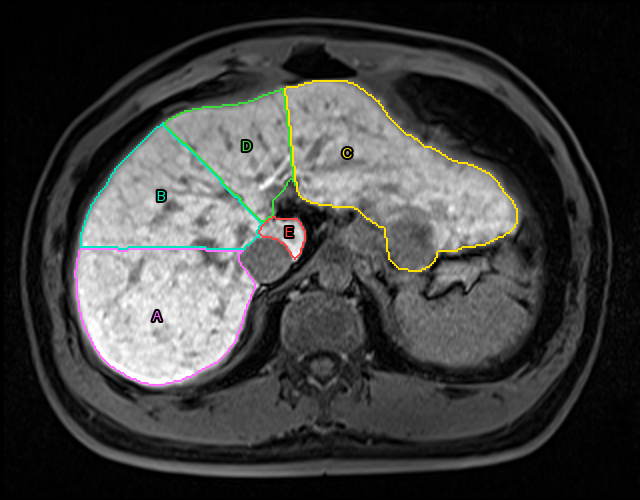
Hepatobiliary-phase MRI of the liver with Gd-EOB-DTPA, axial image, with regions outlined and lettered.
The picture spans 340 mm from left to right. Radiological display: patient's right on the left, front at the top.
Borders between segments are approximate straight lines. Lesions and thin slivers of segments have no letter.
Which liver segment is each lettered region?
A: segment 7
B: segment 8
C: segment 2
D: segment 4
E: segment 1